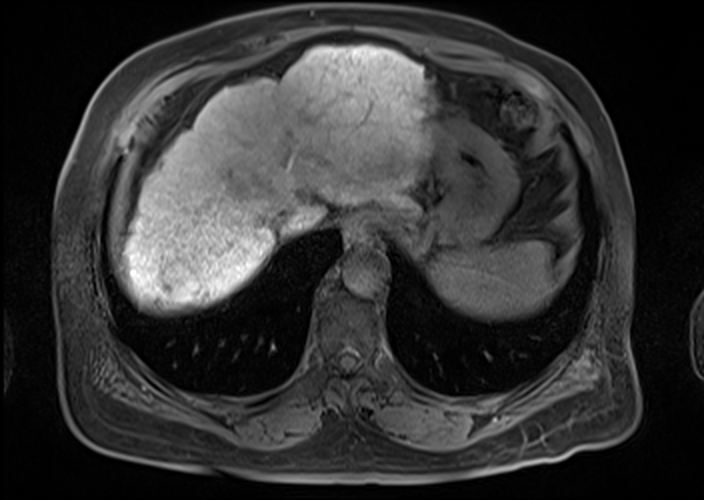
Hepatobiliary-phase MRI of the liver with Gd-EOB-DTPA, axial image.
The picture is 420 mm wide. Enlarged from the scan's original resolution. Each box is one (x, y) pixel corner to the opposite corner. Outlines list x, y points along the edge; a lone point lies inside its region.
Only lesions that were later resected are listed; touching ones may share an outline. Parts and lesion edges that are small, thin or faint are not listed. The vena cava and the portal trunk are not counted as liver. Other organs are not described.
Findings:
- Liver: outline 318,44 391,48 423,66 425,117 411,181 401,193 359,203 336,203 317,193 298,199 323,206 327,213 295,235 282,231 292,210 276,215 269,257 235,291 207,305 154,309 140,301 128,279 124,246 138,215 142,182 220,90 254,78 279,84 286,70
- Spleen: outline 528,242 539,242 549,248 551,291 535,309 501,315 466,311 451,299 446,299 434,281 436,266 442,262
- Lesion: outline 172,262 183,262 189,266 192,272 197,274 199,278 199,291 193,299 183,303 176,303 162,293 158,285 158,278 166,269 166,266; 26 mm across on this slice